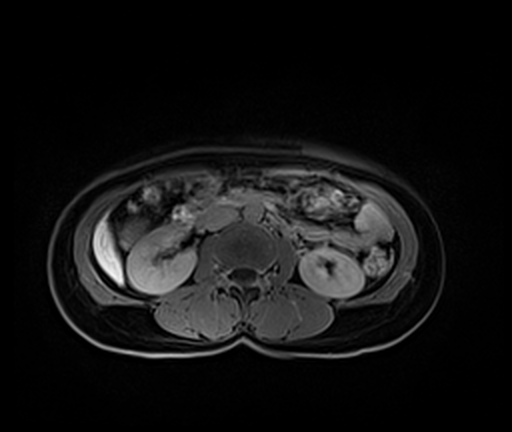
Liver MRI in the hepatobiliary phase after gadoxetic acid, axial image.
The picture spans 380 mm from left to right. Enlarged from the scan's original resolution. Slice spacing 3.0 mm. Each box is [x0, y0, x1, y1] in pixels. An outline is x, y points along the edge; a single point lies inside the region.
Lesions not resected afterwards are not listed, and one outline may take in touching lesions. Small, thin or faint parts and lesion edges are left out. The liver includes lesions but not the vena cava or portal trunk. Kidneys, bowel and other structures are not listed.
{"liver": "outline 102,220 105,222 105,229 107,230 107,235 109,236 111,249 113,250 113,253 121,266 121,275 123,276 123,281 121,283 118,283 100,265 100,262 96,257 96,252 94,251 94,232", "right paraspinal muscle group": "outline 202,288 209,288 212,296 225,296 237,302 239,321 227,335 206,337 198,333 195,337 182,337 179,333 166,329 158,321 156,308 160,304 185,300", "left paraspinal muscle group": "outline 274,294 325,302 333,308 335,319 327,329 311,337 274,337 262,333 252,323 252,304 260,298"}
This slice passes through no resected lesion.